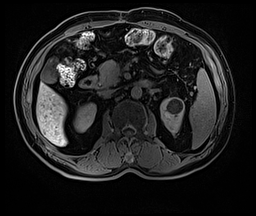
Preoperative liver MRI, hepatobiliary phase (gadoxetate), transverse slice.
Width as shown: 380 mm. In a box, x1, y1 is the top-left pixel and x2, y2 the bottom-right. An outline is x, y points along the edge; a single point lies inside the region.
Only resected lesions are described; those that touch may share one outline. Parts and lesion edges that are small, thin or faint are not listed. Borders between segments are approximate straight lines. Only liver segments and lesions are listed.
{"segment V": "outline 41,83 43,83 50,88 62,99 65,105 65,112 37,116 36,105", "segment VI": "outline 62,113 64,113 62,120 62,132 66,143 64,145 57,145 50,141 43,134 40,129 37,117 43,117"}
No resected lesion lies on this slice.